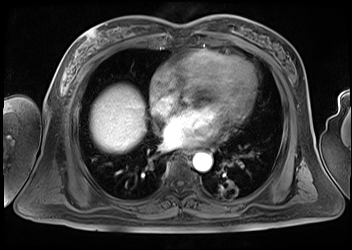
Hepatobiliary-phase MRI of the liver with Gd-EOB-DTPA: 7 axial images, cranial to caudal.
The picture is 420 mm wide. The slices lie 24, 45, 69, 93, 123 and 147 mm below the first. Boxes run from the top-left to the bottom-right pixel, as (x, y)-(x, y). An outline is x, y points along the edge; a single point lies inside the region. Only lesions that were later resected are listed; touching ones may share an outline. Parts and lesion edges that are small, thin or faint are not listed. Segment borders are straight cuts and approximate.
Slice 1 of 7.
Cuts S4 and S8.
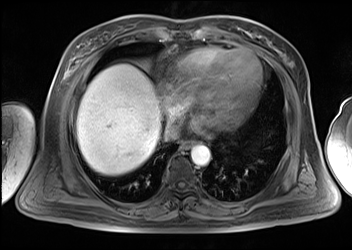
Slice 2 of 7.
Cuts S4, S7 and S8.
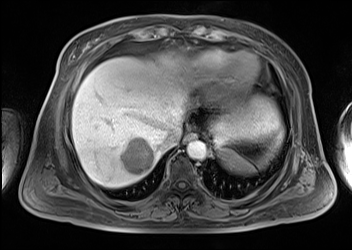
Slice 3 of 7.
Cuts S2, S4, S7 and S8. Hepatic lesion at (120, 136)-(155, 175), in S7, extending into S8, longest diameter 48 mm here, hypointense to the surrounding liver.
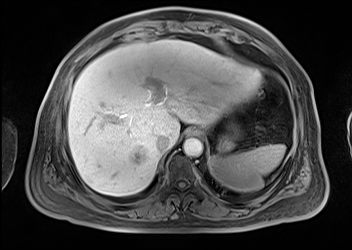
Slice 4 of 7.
Cuts S1, S2, S4, S7 and S8. Hepatic lesion at (132, 146)-(147, 164), in S7, 23 mm across on this slice.
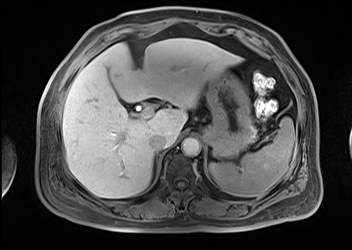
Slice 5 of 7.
Cuts S1, S3, S4, S5 and S6.
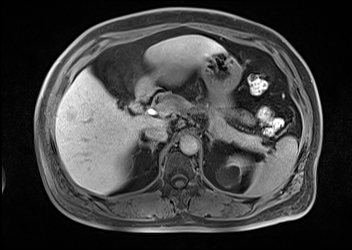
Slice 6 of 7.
Cuts S1, S3, S5 and S6.
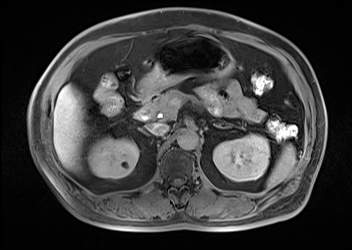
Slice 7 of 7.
Cuts S5 and S6.
Overall: hepatic lesion in S7, extending into S8, up to 48 mm across; later resected.